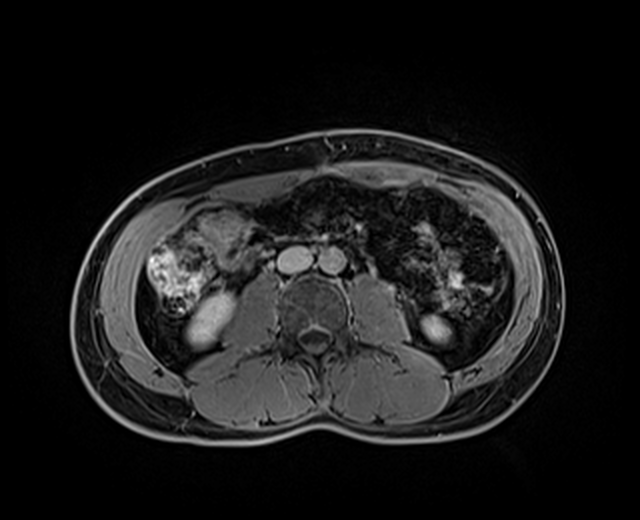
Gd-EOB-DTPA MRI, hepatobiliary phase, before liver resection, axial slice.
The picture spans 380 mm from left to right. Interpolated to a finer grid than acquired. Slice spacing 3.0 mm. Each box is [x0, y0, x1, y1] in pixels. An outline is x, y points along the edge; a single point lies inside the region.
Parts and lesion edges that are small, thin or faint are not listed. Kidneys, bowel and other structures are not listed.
The right paraspinal muscle group lies at [194, 364, 311, 425]. The left paraspinal muscle group is seen at [332, 360, 447, 423].